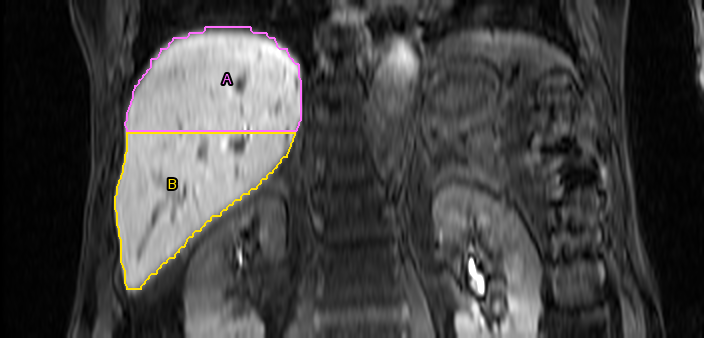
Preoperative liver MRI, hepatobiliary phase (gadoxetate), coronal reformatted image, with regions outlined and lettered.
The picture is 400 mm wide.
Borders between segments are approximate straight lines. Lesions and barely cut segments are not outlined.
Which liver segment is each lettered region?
A: segment VII
B: segment VI